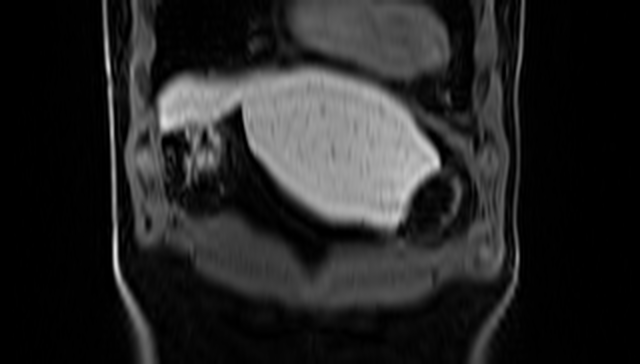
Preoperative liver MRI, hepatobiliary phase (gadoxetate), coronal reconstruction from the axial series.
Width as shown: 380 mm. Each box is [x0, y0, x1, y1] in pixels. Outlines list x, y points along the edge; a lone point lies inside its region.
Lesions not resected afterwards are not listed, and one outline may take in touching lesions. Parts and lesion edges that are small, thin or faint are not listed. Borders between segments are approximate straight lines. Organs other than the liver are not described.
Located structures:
- Segment II: outline 294,66 308,66 311,71 346,71 349,76 374,81 396,96 407,110 260,110 261,106 274,101 294,84
- Segment III: outline 255,111 412,111 427,140 437,147 441,165 428,181 409,193 411,205 403,208 409,216 399,226 324,221 298,201 289,201 282,183 269,176 264,163 252,155 242,116 252,116
- Segment IV: outline 291,66 293,84 252,115 225,110 222,120 164,125 160,107 175,81 200,81 203,86 212,86 215,81 252,76 255,71 288,71
This slice passes through no resected lesion.